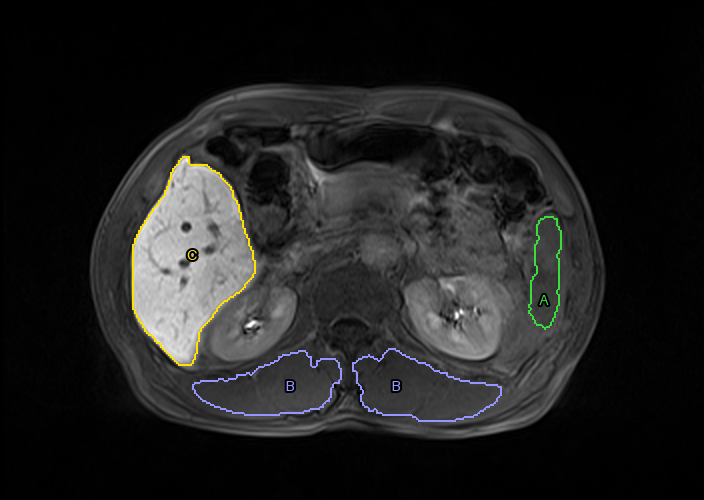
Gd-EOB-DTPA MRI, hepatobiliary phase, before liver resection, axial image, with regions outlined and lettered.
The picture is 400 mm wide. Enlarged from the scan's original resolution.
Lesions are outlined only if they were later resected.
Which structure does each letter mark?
A: spleen
B: paraspinal muscle group
C: liver